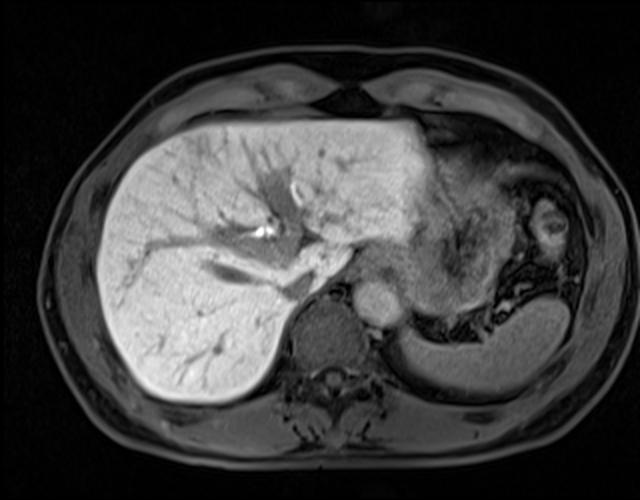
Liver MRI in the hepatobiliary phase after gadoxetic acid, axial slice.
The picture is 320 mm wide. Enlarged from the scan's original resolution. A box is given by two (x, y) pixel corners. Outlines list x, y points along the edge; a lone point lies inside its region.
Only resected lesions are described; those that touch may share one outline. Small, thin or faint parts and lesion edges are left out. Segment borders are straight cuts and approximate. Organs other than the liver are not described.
{"segment I (caudate lobe)": "(322, 258)", "segment II (left lateral section, superior)": "(352, 180)", "segment IV (left medial section)": "(242, 166)", "segment V (right anterior section, inferior)": "(158, 225)", "segment VI (right posterior section, inferior)": "(183, 342)"}
This slice passes through no resected lesion.